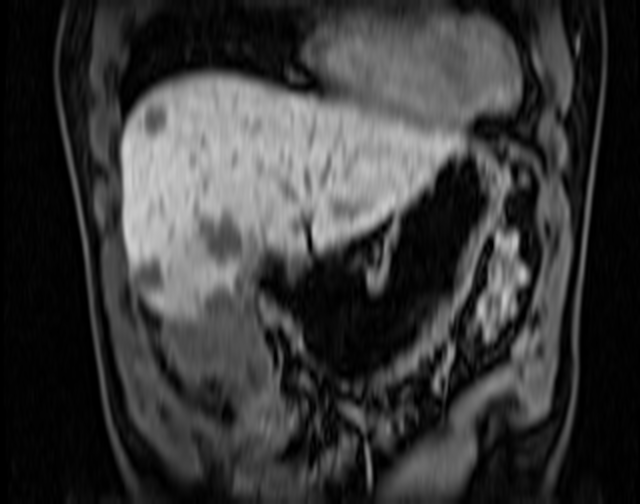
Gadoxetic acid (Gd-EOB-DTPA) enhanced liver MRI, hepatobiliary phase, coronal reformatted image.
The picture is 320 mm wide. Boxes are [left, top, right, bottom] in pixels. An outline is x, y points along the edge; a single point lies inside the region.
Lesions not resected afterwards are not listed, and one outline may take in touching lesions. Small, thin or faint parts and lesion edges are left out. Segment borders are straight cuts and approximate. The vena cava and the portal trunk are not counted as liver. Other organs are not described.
The liver occupies outline 177,77 248,77 319,105 444,126 463,141 370,230 315,244 310,210 304,244 259,244 257,264 237,267 235,292 251,295 245,306 255,309 279,372 279,390 255,414 268,426 233,426 238,393 218,377 193,384 184,376 162,334 164,316 130,278 122,141 142,99. Liver lesion 1 lies at outline 137,259 160,259 167,287 251,295 245,306 267,337 279,390 247,398 245,418 268,426 233,426 238,393 218,377 193,384 184,376 160,323 194,315 198,302 137,293 130,278 and outline 191,210 212,210 213,224 220,222 221,210 230,210 239,225 241,250 258,252 257,264 239,265 236,258 231,258 217,272 216,260 206,257 202,239 190,236 196,229 and box [258, 224, 269, 237], lying in segment V, 106 mm across on this slice (largest piece), hypointense relative to the liver. Liver lesion 2: [142, 98, 167, 139], lying in segment VIII, longest diameter 22 mm here, hypointense to the surrounding liver.